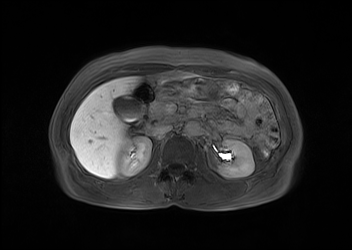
Hepatobiliary-phase MRI of the liver with Gd-EOB-DTPA, axial slice.
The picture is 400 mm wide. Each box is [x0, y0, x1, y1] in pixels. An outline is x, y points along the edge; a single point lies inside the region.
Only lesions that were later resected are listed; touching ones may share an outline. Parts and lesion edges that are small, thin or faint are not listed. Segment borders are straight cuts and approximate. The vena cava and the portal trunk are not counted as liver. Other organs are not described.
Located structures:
- Liver: outline 125,78 136,78 136,81 127,91 111,99 111,109 122,127 125,141 123,147 116,154 113,161 114,175 109,178 105,178 92,173 81,163 71,144 71,128 76,113 92,93 108,82
- Right paraspinal musculature: (146, 188)
- Left paraspinal musculature: (203, 191)
No resected lesion lies on this slice.